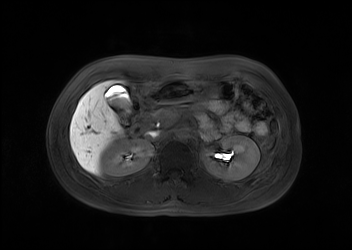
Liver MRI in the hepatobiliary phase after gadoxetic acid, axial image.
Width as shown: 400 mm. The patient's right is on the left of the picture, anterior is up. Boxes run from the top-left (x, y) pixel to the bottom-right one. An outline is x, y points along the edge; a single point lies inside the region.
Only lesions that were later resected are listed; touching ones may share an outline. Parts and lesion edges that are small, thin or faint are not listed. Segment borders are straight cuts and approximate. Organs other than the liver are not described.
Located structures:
- Segment V (right anterior section, inferior): (70, 81) to (122, 153)
- Segment VI (right posterior section, inferior): outline 106,141 110,141 110,144 101,153 99,158 100,175 88,172 79,163 75,154